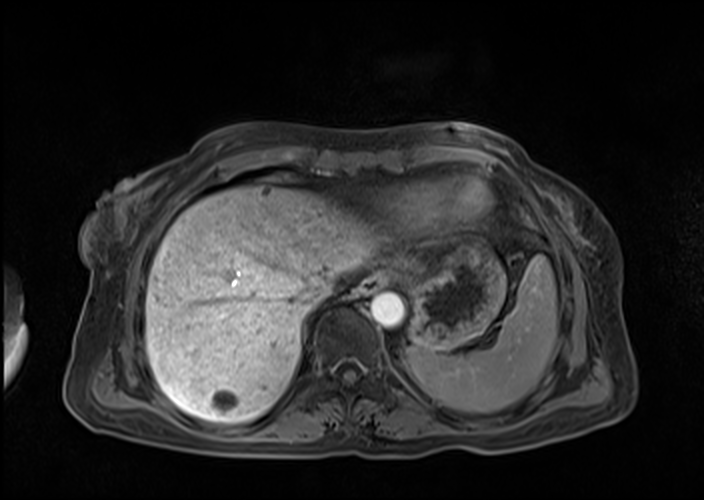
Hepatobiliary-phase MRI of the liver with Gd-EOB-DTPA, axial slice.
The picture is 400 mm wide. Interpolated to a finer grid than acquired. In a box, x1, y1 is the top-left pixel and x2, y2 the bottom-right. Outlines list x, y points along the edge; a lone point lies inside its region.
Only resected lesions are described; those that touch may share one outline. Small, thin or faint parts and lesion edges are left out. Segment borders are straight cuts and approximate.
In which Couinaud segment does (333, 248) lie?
Segment II.
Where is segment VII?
x1=142 y1=298 x2=303 y2=423.
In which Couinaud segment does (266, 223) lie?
Segment IV.
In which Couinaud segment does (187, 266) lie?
Segment VIII.
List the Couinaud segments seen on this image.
Segments II, IV, VII and VIII.
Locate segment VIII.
Outline 174,224 241,250 289,274 303,285 295,297 146,299 152,260.